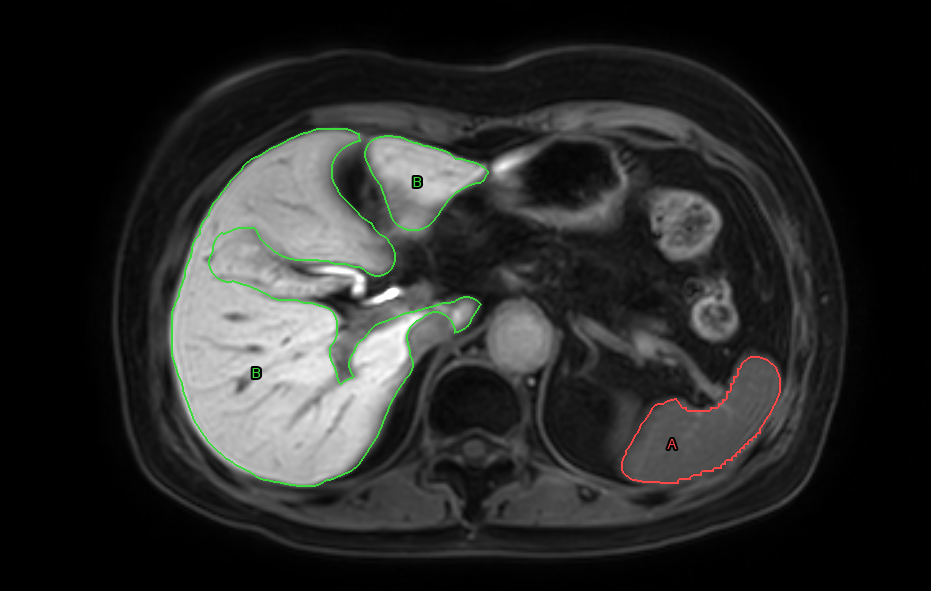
Gd-EOB-DTPA MRI, hepatobiliary phase, before liver resection, axial image, with regions outlined and lettered.
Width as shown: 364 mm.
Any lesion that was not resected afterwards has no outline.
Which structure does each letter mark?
A: spleen
B: liver